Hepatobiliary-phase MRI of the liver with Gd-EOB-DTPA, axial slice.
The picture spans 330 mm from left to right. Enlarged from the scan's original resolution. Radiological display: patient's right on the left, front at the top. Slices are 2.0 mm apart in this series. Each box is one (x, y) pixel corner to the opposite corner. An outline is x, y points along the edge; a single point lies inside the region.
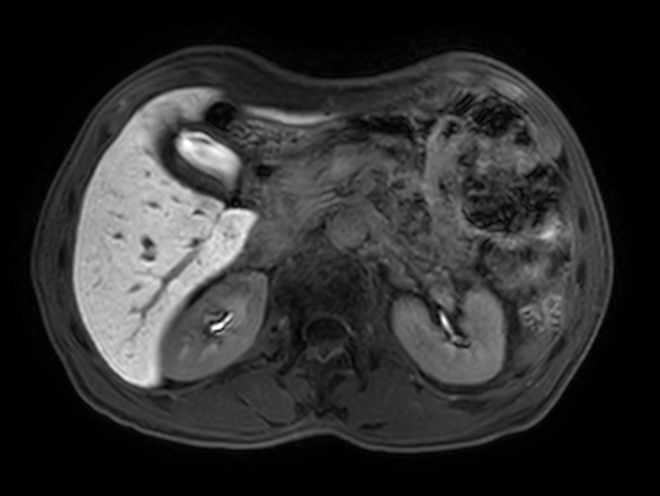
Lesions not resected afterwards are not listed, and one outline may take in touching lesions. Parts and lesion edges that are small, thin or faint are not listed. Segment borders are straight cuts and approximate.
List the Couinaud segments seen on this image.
Segments IV, V and VI.
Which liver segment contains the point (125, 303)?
Segment VI.
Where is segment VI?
Outline 230,250 237,253 200,281 163,326 157,344 155,383 138,385 116,373 98,351 82,321 74,293 74,258.